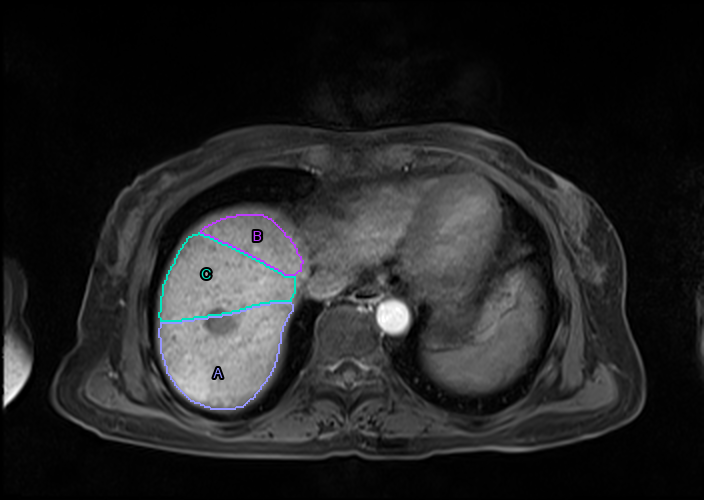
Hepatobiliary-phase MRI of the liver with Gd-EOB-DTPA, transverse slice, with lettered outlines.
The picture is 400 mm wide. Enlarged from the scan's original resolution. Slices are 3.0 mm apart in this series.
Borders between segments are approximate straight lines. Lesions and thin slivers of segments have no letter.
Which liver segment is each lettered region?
A: segment 7
B: segment 4
C: segment 8